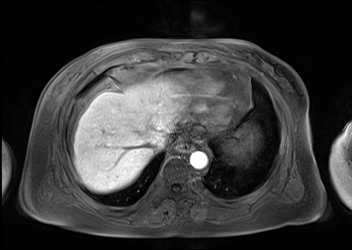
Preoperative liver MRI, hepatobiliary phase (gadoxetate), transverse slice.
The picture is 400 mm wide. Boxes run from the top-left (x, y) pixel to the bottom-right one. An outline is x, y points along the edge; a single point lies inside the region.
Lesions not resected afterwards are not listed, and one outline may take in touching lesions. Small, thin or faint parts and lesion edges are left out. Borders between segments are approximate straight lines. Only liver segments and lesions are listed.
{"Couinaud segment I": "outline 160,136 165,136 166,137 166,144 164,148 158,149 158,148 155,145 155,141", "Couinaud segment II": "outline 160,79 173,81 180,87 185,89 190,95 190,101 185,109 185,114 175,131 168,133 166,136 158,136 154,142 153,81", "Couinaud segment IV": "outline 147,81 152,81 152,141 135,130 133,127 120,119 119,117 113,115 98,104 93,102 102,94 124,94 133,86", "Couinaud segment VII": "outline 140,148 152,149 153,155 131,182 118,189 104,191 93,188 81,178 74,164 74,160 77,159 121,153 122,151", "Couinaud segment VIII": "outline 91,103 98,105 106,112 119,118 120,120 133,128 135,131 149,139 150,142 144,147 73,159 75,131 80,118"}
No resected lesion lies on this slice.